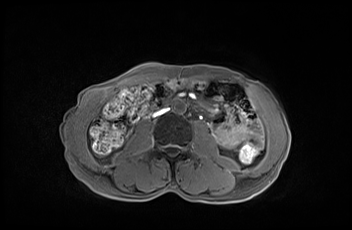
Gd-EOB-DTPA MRI, hepatobiliary phase, before liver resection, transverse slice.
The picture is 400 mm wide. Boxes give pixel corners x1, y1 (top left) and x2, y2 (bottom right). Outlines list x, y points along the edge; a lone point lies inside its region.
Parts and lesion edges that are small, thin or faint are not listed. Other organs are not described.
The right paraspinal muscle group occupies outline 135,163 141,163 147,166 149,170 152,165 163,164 165,168 165,176 162,179 164,183 150,190 141,189 135,183 130,187 121,184 115,174 117,168. The left paraspinal muscle group lies at outline 187,162 191,162 195,168 201,167 203,165 220,168 231,175 232,181 228,187 222,190 212,190 206,187 198,191 189,191 181,186 181,181 178,178 180,166.